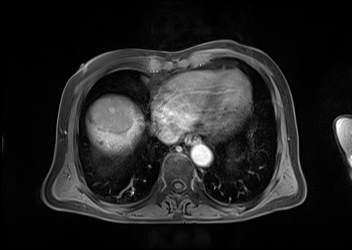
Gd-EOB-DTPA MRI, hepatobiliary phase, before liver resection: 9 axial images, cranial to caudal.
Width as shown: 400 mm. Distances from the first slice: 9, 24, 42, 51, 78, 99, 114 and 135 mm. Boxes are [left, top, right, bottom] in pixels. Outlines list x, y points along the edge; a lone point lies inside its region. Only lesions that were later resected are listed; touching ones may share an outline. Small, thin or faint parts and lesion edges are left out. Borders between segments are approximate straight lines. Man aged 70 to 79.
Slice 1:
Cuts segments 4 and 8. Hepatic lesion at [92, 95, 134, 132], in segment 8, partly also segment 4, measuring 51 mm on this slice, hypointense to the surrounding liver.
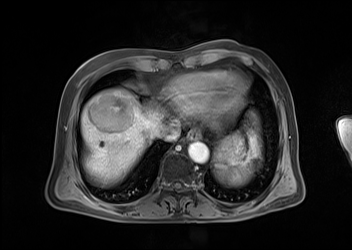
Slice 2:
Cuts segments 4, 7 and 8. Hepatic lesion at [88, 94, 136, 134], located in segment 8, extending into segment 4, measuring 57 mm on this slice, darker than the surrounding parenchyma.
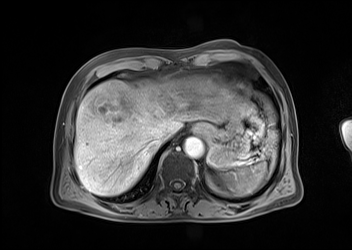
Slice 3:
Cuts segments 1, 2, 4, 7 and 8. Hepatic lesion at [94, 93, 133, 122], located in segment 8 with extension into segment 4, longest diameter 47 mm here.
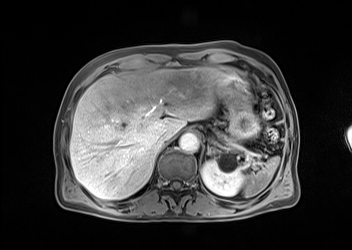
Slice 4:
Cuts segments 1, 2, 4, 7 and 8.
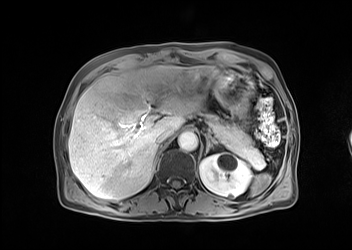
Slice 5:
Cuts segments 1, 3, 4, 6 and 8.
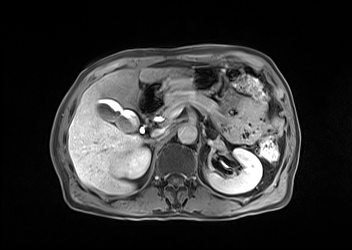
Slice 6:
Cuts segments 3, 4, 5 and 6.
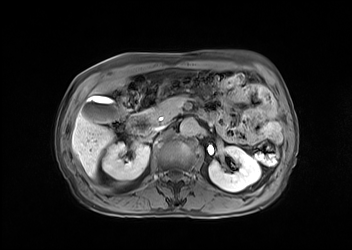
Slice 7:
Cuts the liver.
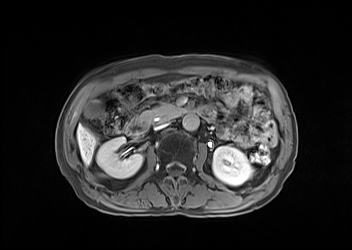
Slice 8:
Cuts the liver.
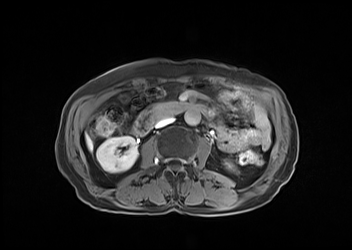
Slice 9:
Cuts the liver.
Summary: hepatic lesion in segment 8, partly also segment 4, up to 57 mm across; later resected. Pathology result on record: hepatocellular carcinoma. Non-tumoral liver on pathology: fibrosis or cirrhosis.